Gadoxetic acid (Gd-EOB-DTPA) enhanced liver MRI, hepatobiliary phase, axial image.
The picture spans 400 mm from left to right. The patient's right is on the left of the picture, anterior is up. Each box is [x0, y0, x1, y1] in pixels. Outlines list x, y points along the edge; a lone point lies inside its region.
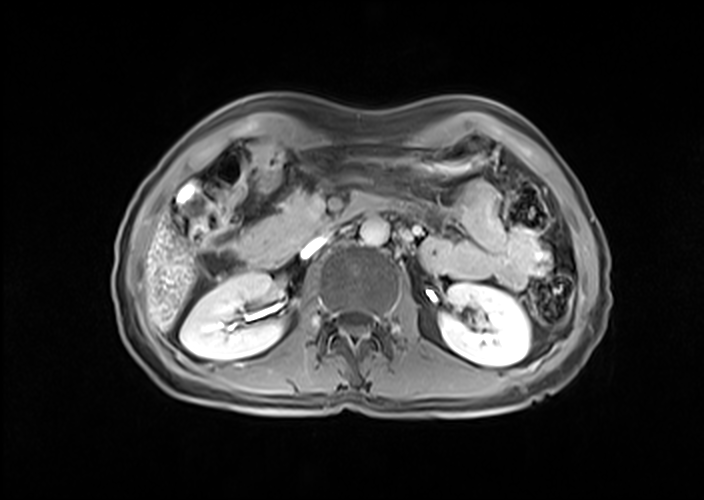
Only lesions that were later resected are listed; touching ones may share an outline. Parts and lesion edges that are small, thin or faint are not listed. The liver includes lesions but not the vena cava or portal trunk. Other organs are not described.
{"liver": "[146, 214, 195, 331]", "right paraspinal musculature": "[218, 348, 349, 395]", "left paraspinal musculature": "[360, 354, 497, 397]"}
This slice passes through no resected lesion.